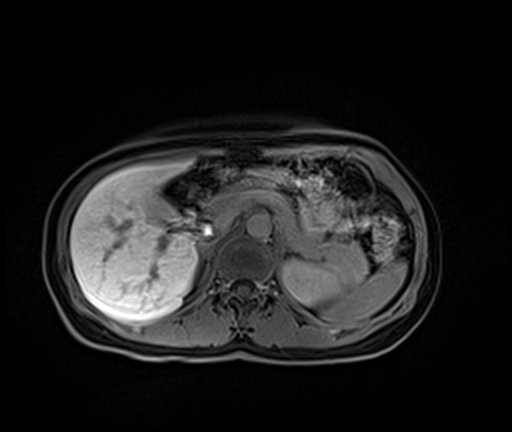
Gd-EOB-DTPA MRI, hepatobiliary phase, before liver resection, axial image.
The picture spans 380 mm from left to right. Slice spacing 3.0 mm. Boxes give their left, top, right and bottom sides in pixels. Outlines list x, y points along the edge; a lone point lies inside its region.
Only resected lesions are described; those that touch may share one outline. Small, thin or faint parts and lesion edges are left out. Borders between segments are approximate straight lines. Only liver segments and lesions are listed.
Segment IV occupies outline (162, 164) (183, 164) (183, 169) (179, 173) (168, 177) (157, 188) (157, 199) (153, 201) (147, 195) (144, 195) (124, 173) (124, 170) (137, 168) (138, 166) (161, 166). Segment V is seen at left=70, top=172, right=193, bottom=251. Segment VI lies at left=72, top=248, right=197, bottom=319.